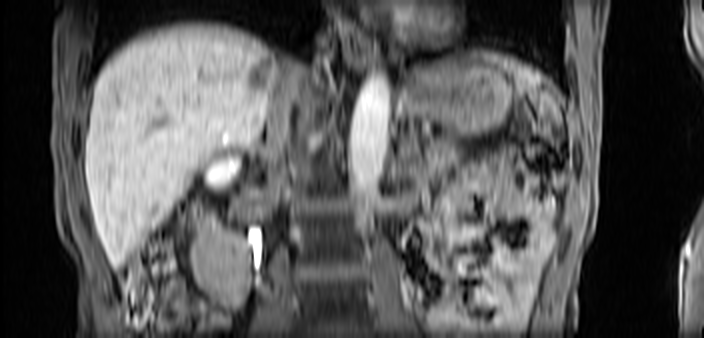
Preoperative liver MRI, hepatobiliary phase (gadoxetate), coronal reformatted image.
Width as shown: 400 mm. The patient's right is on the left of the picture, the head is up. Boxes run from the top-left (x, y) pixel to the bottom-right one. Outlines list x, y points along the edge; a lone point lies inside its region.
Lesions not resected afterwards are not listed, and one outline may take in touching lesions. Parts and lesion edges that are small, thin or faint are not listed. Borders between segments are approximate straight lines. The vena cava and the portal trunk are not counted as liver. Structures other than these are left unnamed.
Liver: outline 173,21 236,26 243,37 265,48 259,56 267,72 255,88 264,90 269,101 269,125 261,128 261,141 254,147 229,147 205,157 185,180 183,199 141,233 145,241 133,244 118,273 98,236 88,194 86,138 94,85 127,42 147,26 171,26.
This slice passes through no resected lesion.